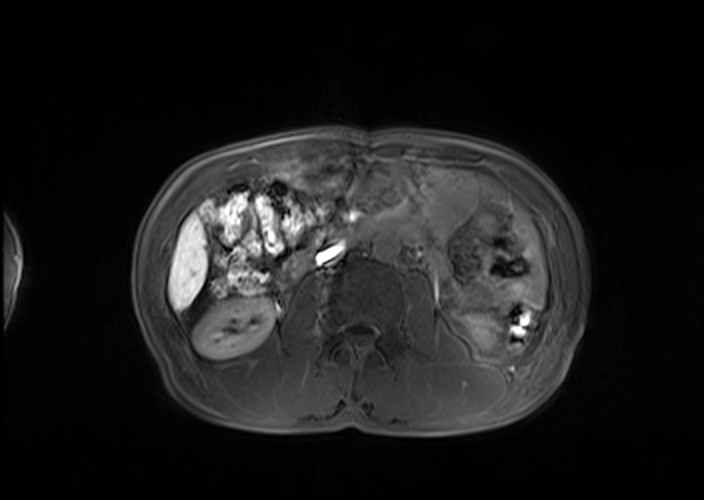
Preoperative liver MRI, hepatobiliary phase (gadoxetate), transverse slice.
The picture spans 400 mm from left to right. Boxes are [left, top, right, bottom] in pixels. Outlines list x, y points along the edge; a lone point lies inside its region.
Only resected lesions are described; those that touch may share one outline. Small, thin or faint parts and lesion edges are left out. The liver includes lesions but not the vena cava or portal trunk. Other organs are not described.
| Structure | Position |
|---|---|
| liver | outline 192,210 203,218 207,234 207,271 195,301 187,309 176,311 168,299 168,276 180,224 |
| right paraspinal muscle group (erector spinae) | outline 296,356 313,356 313,363 318,368 337,364 347,370 349,389 335,404 331,415 310,415 291,421 256,417 236,403 222,389 218,379 236,370 |
| left paraspinal muscle group (erector spinae) | outline 400,360 436,366 483,364 501,376 505,387 503,393 477,415 443,421 401,417 380,419 366,401 366,372 380,366 397,370 |